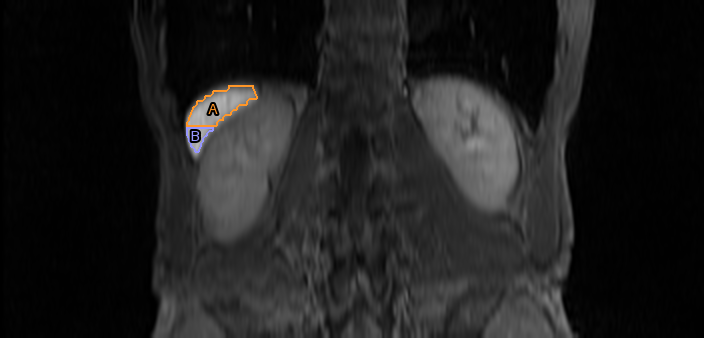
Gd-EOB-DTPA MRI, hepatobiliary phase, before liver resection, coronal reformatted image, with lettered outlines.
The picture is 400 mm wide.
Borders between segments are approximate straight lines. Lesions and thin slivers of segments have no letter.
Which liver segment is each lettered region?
A: segment VII (right posterior section, superior)
B: segment VI (right posterior section, inferior)